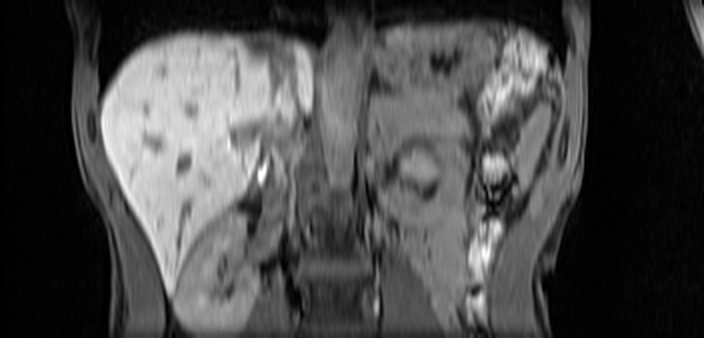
Gd-EOB-DTPA MRI, hepatobiliary phase, before liver resection, coronal reformat.
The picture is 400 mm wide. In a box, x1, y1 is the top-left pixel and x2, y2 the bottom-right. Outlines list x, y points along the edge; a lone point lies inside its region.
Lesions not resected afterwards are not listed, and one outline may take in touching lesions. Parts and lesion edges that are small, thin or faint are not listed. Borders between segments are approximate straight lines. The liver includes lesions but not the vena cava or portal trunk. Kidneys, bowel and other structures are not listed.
Liver: outline 171,32 224,32 227,37 242,37 245,42 254,42 257,48 263,48 269,64 271,109 259,120 243,120 240,126 229,128 231,137 257,138 257,157 249,178 241,194 195,233 183,254 173,289 166,289 144,223 136,215 104,146 102,107 122,64 147,42 156,42 and outline 297,42 303,43 311,59 313,98 310,110 301,110 298,115 293,117 293,120 286,120 286,117 276,109 276,101 278,96 282,95 288,85 292,83 294,77 294,48. The spleen is seen at outline 539,106 549,112 549,125 529,170 531,178 527,188 522,189 521,194 510,194 511,190 522,189 514,172 518,167 514,149 528,117.